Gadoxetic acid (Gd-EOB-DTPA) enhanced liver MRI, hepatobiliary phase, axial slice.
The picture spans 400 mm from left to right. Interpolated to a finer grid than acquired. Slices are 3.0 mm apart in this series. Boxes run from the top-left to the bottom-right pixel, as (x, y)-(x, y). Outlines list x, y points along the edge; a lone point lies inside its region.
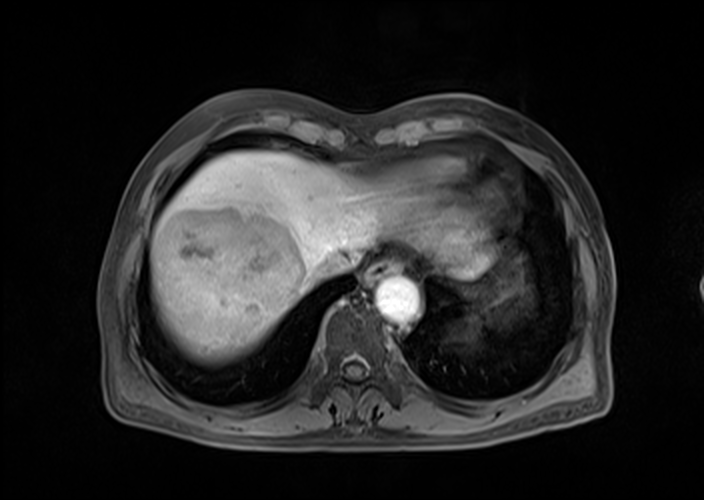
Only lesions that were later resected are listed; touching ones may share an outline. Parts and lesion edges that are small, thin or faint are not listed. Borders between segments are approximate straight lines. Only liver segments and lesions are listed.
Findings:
- Segment II: outline (376, 188) (399, 194) (416, 214) (422, 216) (441, 214) (452, 208) (469, 212) (495, 244) (493, 265) (473, 279) (456, 279) (435, 257) (410, 245) (409, 229) (382, 233) (365, 245) (356, 245)
- Segment IV: outline (240, 152) (289, 154) (310, 164) (331, 168) (362, 188) (375, 188) (355, 245) (330, 249) (218, 161)
- Segment VII: outline (306, 282) (309, 285) (305, 291) (239, 357) (217, 363) (194, 359) (176, 345) (166, 325) (168, 318)
- Segment VIII: outline (216, 160) (323, 242) (329, 251) (305, 283) (168, 317) (164, 321) (156, 307) (150, 271) (154, 230) (162, 212) (178, 192) (204, 166)
- Liver lesion: outline (186, 208) (265, 212) (289, 226) (303, 258) (303, 283) (263, 335) (239, 357) (217, 363) (190, 357) (176, 345) (156, 307) (150, 271) (154, 236) (158, 235) (158, 228) (168, 216); in segment VIII with extension into segment VII; measuring 93 mm on this slice